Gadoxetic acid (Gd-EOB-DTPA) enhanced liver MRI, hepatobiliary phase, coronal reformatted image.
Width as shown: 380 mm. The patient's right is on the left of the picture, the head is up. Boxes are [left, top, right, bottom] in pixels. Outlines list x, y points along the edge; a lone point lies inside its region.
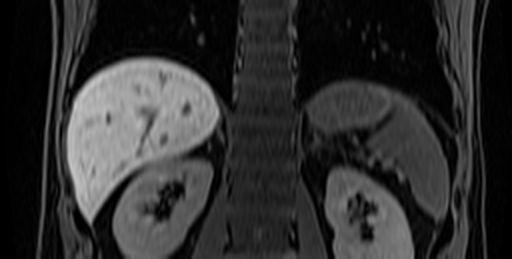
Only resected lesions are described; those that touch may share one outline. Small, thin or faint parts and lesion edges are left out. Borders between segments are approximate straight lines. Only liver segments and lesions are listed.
S6 occupies outline 71,121 215,121 215,124 198,145 192,145 184,153 178,153 176,157 165,157 162,161 145,161 131,169 109,191 93,217 85,218 78,205 68,160. S7 lies at [72, 57, 217, 120]. S8 occupies outline 93,77 95,77 95,79 97,83 96,84 93,84 91,86 87,95 85,96 82,100 81,100 79,97 78,97 76,100 76,98 78,96 78,94 82,91 84,86 86,85.
This slice passes through no resected lesion.